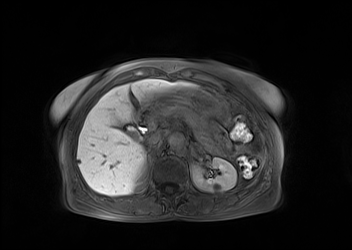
Preoperative liver MRI, hepatobiliary phase (gadoxetate), transverse slice.
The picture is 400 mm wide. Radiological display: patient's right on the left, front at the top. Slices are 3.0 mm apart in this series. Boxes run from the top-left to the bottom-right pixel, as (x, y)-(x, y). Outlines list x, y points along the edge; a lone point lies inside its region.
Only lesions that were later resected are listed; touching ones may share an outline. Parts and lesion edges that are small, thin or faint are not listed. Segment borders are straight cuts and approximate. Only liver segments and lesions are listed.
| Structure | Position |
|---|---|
| segment III | outline (146, 78) (161, 79) (168, 82) (174, 82) (176, 80) (182, 80) (186, 82) (197, 84) (198, 86) (170, 87) (169, 89) (151, 94) (147, 97) (145, 97) (144, 99) (139, 99) (131, 89) (131, 84) |
| segment IV | outline (130, 83) (128, 97) (133, 104) (134, 112) (120, 123) (96, 106) (95, 104) (104, 94) (108, 93) (115, 87) |
| segment V | outline (94, 105) (119, 123) (121, 125) (120, 129) (137, 142) (139, 145) (80, 168) (77, 163) (78, 139) (83, 122) (89, 110) |
| segment VI | outline (138, 146) (143, 148) (145, 156) (137, 178) (135, 189) (131, 193) (124, 195) (109, 195) (94, 190) (86, 182) (81, 170) (82, 168) |
No resected lesion lies on this slice.